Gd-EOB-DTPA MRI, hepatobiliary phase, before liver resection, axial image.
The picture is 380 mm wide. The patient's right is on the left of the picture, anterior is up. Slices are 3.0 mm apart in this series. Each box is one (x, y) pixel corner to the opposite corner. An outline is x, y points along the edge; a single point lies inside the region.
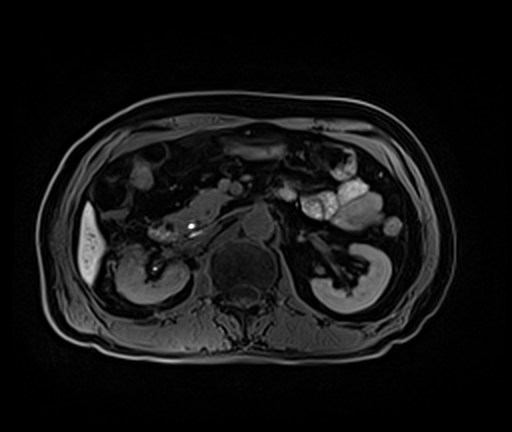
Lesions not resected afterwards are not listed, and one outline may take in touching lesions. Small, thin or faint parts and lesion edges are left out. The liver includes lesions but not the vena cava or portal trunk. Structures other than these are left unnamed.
Liver: (78, 204) to (103, 283). The right back muscle group (paraspinal) occupies (106, 298) to (239, 353). The left back muscle group (paraspinal) occupies outline 278,300 314,324 326,328 361,330 361,341 351,349 315,353 306,353 303,349 270,347 252,333 252,324 257,322 260,316 273,310.